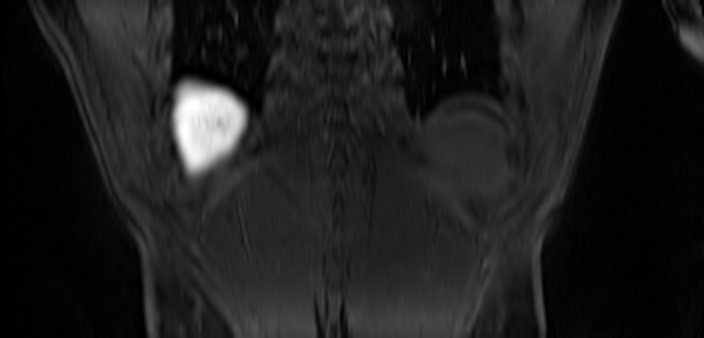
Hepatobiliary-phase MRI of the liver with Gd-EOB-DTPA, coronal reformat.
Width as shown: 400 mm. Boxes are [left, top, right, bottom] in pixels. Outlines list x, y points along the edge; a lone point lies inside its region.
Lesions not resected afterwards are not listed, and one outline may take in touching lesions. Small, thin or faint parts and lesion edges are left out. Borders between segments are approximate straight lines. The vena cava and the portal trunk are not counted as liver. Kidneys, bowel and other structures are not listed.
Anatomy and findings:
- Liver: outline 176,85 227,85 229,90 247,101 245,120 235,133 235,141 241,146 229,149 231,157 215,157 216,168 184,167 188,159 178,151 180,143 174,109
- Spleen: outline 457,111 476,111 497,128 493,135 501,157 491,167 499,170 501,183 492,189 471,189 432,157 438,128
No resected lesion lies on this slice.